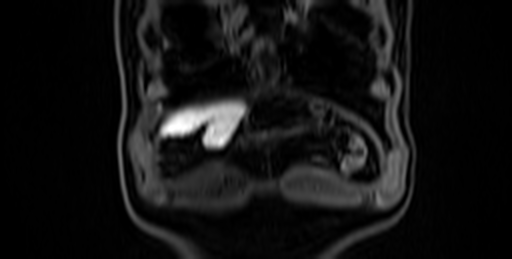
Liver MRI in the hepatobiliary phase after gadoxetic acid, coronal reconstruction from the axial series.
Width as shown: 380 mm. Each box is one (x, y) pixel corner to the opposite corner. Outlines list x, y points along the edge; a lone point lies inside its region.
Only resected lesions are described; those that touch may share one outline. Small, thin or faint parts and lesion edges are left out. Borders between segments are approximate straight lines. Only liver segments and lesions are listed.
{"segment III": "outline 211,105 243,106 243,112 237,118 237,124 233,132 216,149 211,149 209,145 204,144 204,134 208,128 208,122 202,120 202,118", "segment IV": "outline 183,109 204,109 205,112 199,124 188,133 163,133 162,126"}
No lesion that was later resected is cut by this slice.